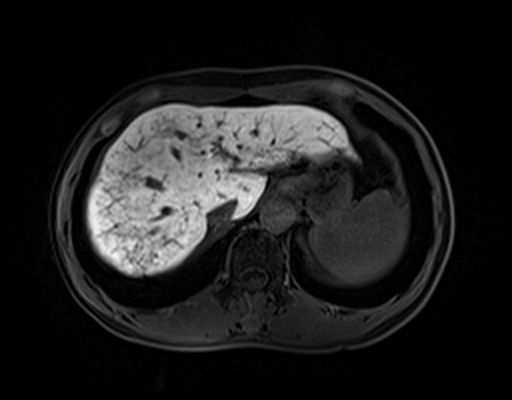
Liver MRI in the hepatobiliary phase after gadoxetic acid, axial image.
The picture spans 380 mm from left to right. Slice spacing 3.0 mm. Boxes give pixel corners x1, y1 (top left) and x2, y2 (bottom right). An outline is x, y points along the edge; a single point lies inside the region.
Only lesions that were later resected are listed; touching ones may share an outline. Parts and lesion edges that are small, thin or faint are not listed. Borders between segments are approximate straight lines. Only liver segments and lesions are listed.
Findings:
- Segment 1: outline 228,172 259,172 265,176 261,195 255,205 241,217 234,217 236,202 233,199 224,201 220,193 222,180
- Segment 2: outline 258,106 307,106 329,114 345,130 347,143 357,157 352,159 347,149 334,149 319,157 292,155 285,161 262,167 259,171 238,171 236,158 228,147 224,133 222,108
- Segment 4: outline 168,104 221,108 221,125 231,152 233,171 225,174 219,189 194,171 163,141 135,125 130,125 138,116
- Segment 7: outline 94,208 142,212 205,210 205,233 199,243 177,265 155,273 134,275 112,265 96,249 88,227 88,210
- Segment 8: outline 128,126 135,126 163,142 194,172 217,188 223,201 209,211 142,211 113,207 88,209 90,190 100,173 106,152